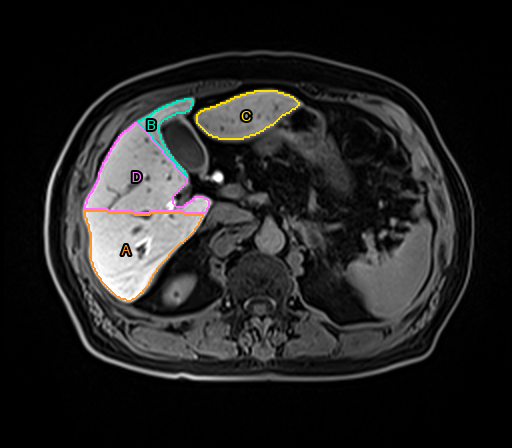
Hepatobiliary-phase MRI of the liver with Gd-EOB-DTPA, transverse slice, with lettered outlines.
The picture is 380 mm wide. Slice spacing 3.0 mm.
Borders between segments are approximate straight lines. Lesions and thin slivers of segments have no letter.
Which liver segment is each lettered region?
A: segment VI (right posterior section, inferior)
B: segment IV (left medial section)
C: segment III (left lateral section, inferior)
D: segment V (right anterior section, inferior)